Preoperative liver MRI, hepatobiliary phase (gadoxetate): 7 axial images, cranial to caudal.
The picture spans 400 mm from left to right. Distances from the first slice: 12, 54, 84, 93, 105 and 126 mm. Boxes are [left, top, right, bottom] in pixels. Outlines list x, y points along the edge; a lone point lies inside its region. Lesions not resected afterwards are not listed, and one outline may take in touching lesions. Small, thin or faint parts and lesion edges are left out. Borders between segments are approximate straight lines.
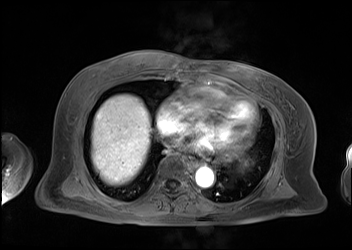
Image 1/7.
Cuts segments IV, VII and VIII.
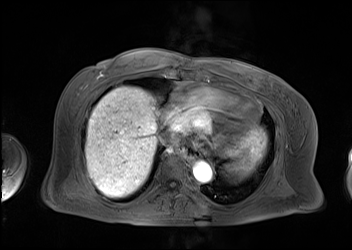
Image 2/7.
Cuts segments II, IV, VII and VIII.
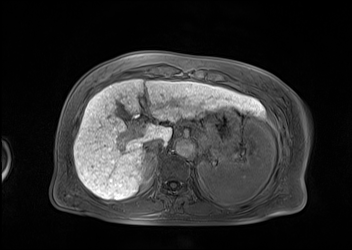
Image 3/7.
Cuts segments I, III, IV, VII and VIII.
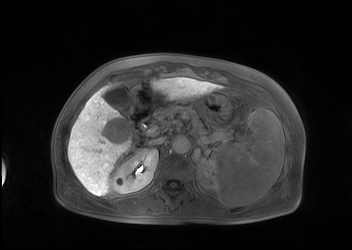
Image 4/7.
Cuts segments III, V and VI. Lesion at [101, 117, 131, 144], in segment V, 36 mm across on this slice, hypointense to the surrounding liver.
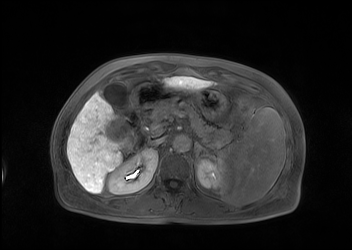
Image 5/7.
Cuts segments III, V and VI. Lesion at [103, 119, 130, 143], lying in segment V, longest diameter 33 mm here, darker than the surrounding parenchyma.
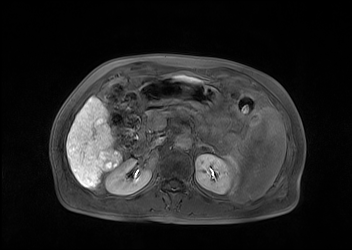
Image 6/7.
Cuts segments III, V and VI.
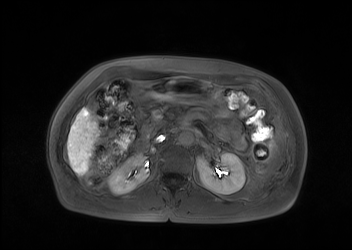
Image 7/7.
Cuts the liver.
Impression: lesion in segment V, up to 36 mm across; later resected.